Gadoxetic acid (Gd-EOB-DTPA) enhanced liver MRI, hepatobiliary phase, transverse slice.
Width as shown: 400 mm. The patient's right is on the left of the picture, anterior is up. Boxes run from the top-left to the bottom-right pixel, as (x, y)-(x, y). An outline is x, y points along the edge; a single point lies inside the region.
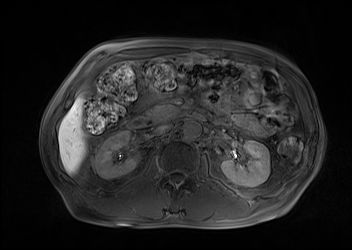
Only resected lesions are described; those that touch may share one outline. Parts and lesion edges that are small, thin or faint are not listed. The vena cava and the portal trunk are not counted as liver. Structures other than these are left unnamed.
Anatomy and findings:
- Liver: (59, 97)-(84, 174)
- Right paraspinal muscle group (erector spinae): (100, 184)-(170, 218)
- Left paraspinal muscle group (erector spinae): (180, 184)-(248, 219)
No lesion that was later resected is cut by this slice.